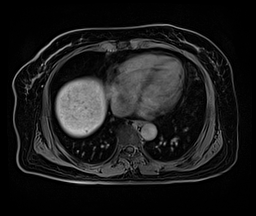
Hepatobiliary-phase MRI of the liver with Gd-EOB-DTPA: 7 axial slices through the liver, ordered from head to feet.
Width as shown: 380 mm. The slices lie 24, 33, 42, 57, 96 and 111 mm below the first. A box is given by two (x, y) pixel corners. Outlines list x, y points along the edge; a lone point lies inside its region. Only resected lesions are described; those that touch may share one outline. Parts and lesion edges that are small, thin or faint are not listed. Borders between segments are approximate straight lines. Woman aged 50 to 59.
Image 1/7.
Seen here: segments IV, VII and VIII.
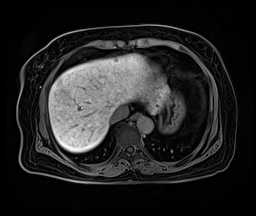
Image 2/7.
Seen here: segments II, IV, VII and VIII. Focal liver lesion at (114, 57)-(118, 61), located in segment II, longest diameter 8 mm here, darker than the surrounding parenchyma.
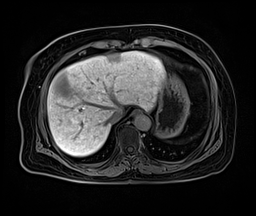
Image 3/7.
Seen here: segments II, IV, VII and VIII. Focal liver lesion at (107, 53)-(120, 62), in segment II, 22 mm across on this slice, hypointense relative to the liver.
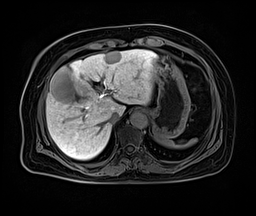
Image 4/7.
Seen here: segments I, III, IV, VII and VIII. Focal liver lesion at (104, 51)-(121, 63), lying in segment III, measuring 28 mm on this slice, hypointense relative to the liver.
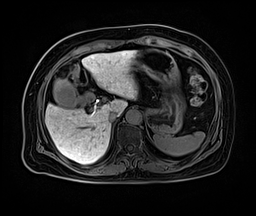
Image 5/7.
Seen here: segments I, III, V and VI.
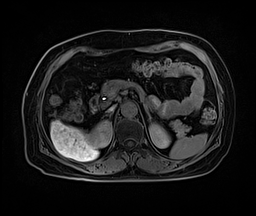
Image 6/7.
Seen here: segments V and VI.
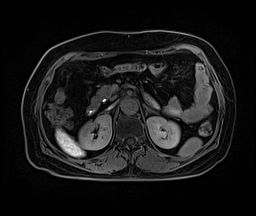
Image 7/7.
Seen here: the liver.
Summary: focal liver lesion in segments II and III, up to 29 mm across; later resected. Pathology after resection: liver fibrosis. Non-tumoral liver on pathology: fibrosis or cirrhosis.